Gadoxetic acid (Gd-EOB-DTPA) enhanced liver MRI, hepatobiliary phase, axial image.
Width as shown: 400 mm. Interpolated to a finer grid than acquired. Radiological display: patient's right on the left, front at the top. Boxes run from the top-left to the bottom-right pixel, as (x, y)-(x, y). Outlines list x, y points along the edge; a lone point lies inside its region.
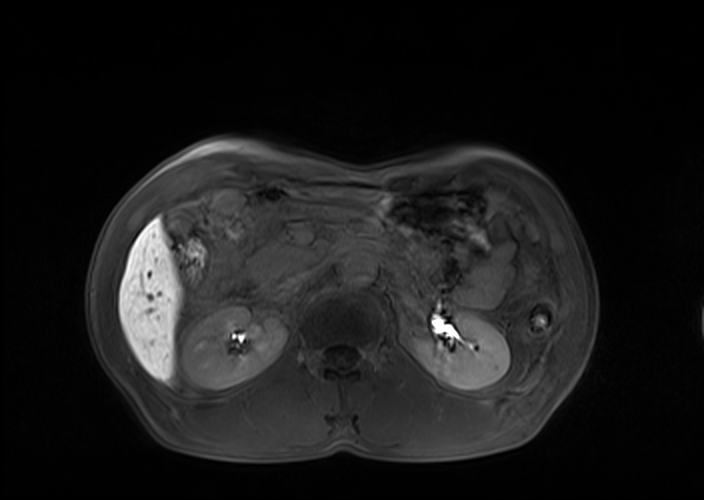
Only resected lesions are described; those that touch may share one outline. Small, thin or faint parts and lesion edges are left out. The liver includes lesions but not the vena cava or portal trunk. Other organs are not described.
The liver occupies (120, 218)-(179, 379). The right paraspinal muscle group lies at (295, 413). The left paraspinal muscle group occupies (348, 372)-(499, 447).
No lesion that was later resected is cut by this slice.